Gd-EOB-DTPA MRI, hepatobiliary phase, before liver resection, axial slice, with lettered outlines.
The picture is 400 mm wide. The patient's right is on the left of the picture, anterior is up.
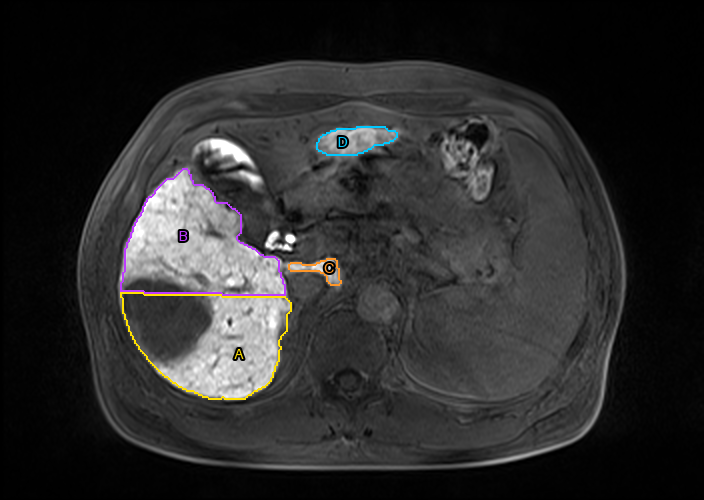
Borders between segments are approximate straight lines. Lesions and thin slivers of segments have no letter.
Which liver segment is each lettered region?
A: segment VI (right posterior section, inferior)
B: segment V (right anterior section, inferior)
C: segment I (caudate lobe)
D: segment III (left lateral section, inferior)